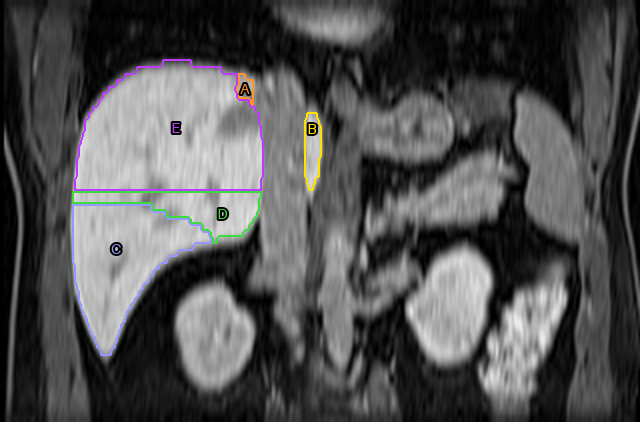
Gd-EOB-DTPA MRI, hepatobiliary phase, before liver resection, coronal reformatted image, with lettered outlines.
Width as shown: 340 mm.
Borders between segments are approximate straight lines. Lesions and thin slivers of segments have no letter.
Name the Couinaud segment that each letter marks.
A: Couinaud segment VII
B: Couinaud segment I
C: Couinaud segment VI
D: Couinaud segment V
E: Couinaud segment VIII